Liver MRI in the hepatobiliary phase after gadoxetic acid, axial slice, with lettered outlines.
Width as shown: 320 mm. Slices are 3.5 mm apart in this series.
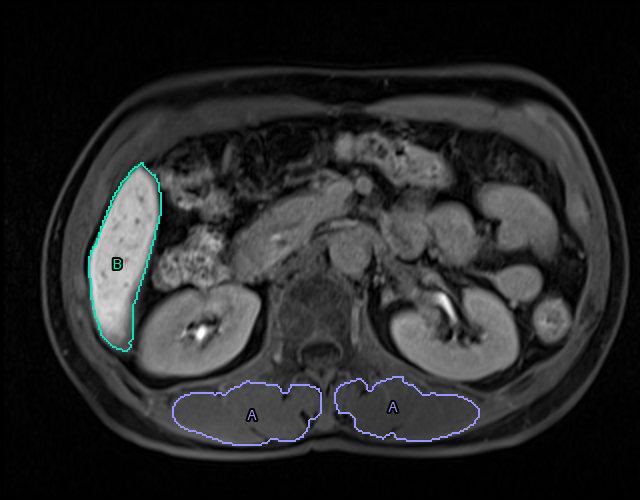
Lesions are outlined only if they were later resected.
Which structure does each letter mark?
A: paraspinal muscle group (erector spinae)
B: liver